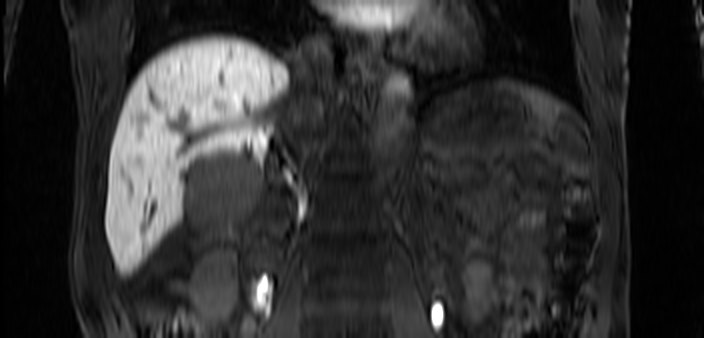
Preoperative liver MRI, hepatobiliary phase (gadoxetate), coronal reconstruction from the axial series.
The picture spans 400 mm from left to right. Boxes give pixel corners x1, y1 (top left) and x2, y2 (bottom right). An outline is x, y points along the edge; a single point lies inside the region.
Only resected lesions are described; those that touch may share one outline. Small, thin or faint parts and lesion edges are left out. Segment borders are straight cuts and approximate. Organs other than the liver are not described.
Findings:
- Segment 5: (152, 187)
- Segment 6: (126, 259)
- Segment 8: (220, 88)
- Liver lesion: x1=182 y1=153 x2=265 y2=231; in segment 5; 52 mm across on this slice; hypointense relative to the liver